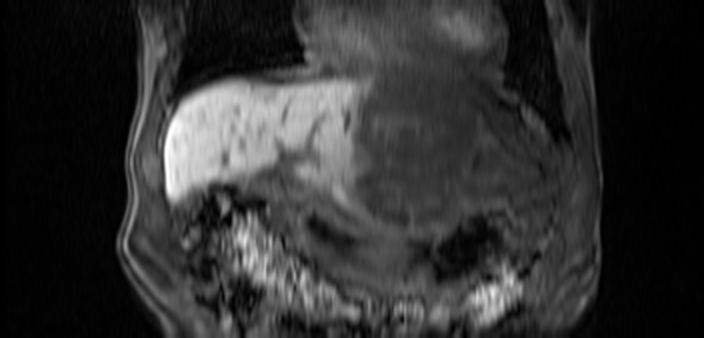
Preoperative liver MRI, hepatobiliary phase (gadoxetate), coronal reformatted image.
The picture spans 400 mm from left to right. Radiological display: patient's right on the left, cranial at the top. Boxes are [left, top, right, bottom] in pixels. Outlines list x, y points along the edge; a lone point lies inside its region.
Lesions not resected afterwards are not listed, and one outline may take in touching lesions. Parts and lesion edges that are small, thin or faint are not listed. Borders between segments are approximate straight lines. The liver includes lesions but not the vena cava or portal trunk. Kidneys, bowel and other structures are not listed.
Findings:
- Liver: outline 381,74 448,74 482,90 501,117 485,122 487,135 504,137 517,164 537,165 525,194 512,205 453,200 428,231 379,237 362,221 349,221 324,184 291,179 294,165 312,154 289,147 254,179 197,189 170,209 162,143 170,112 193,90 221,79 308,85
- Lesion: outline 381,74 448,74 482,90 501,117 485,122 487,135 505,138 515,164 537,165 525,194 512,205 465,205 459,194 414,237 369,231 365,216 344,209 352,162 344,133; lying in Couinaud segments II and III; longest diameter 113 mm here; hypointense relative to the liver